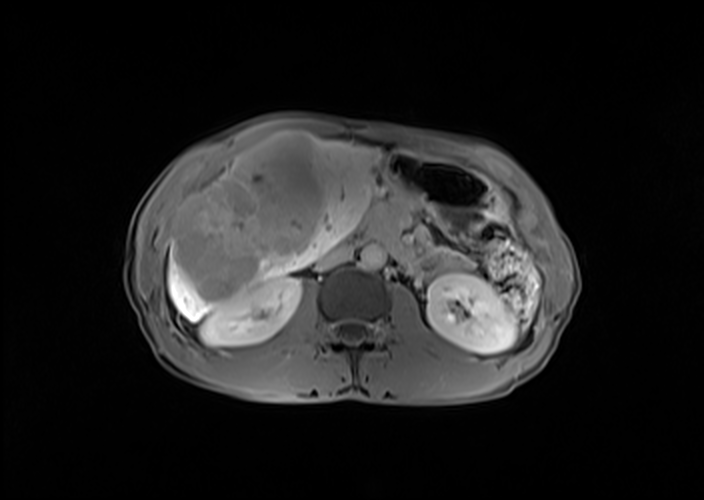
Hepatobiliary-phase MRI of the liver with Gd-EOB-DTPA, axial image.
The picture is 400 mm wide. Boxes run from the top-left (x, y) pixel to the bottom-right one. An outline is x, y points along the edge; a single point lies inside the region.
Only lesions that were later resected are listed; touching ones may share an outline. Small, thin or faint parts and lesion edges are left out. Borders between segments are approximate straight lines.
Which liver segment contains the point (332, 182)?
S4.
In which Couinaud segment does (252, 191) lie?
S5.
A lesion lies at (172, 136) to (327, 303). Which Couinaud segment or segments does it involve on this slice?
S4, S5 and S6.
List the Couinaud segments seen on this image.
S4, S5 and S6.
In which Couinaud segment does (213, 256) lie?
S6.